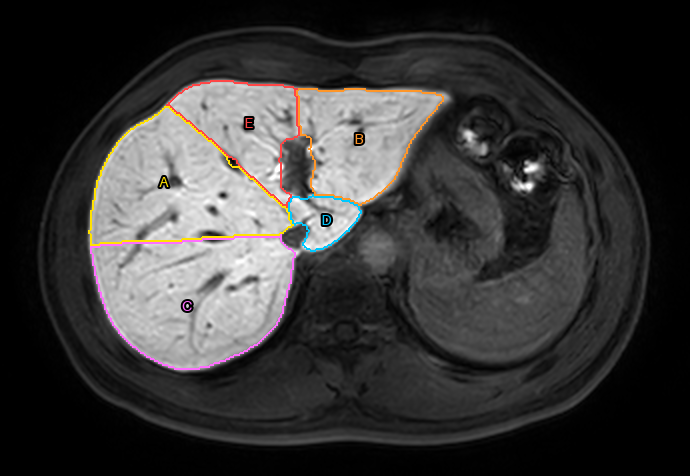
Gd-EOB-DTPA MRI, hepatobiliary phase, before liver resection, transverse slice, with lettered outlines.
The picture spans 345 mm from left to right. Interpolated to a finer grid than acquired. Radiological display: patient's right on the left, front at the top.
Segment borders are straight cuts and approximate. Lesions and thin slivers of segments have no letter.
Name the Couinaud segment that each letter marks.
A: segment VIII
B: segment III
C: segment VII
D: segment I
E: segment IV